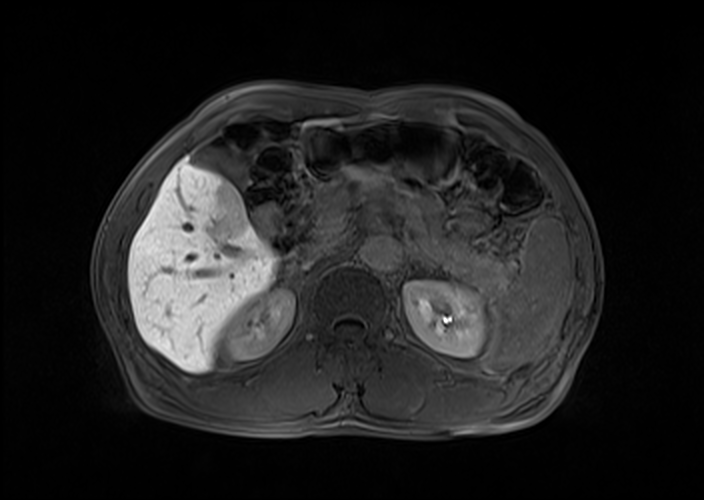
Gadoxetic acid (Gd-EOB-DTPA) enhanced liver MRI, hepatobiliary phase, axial slice.
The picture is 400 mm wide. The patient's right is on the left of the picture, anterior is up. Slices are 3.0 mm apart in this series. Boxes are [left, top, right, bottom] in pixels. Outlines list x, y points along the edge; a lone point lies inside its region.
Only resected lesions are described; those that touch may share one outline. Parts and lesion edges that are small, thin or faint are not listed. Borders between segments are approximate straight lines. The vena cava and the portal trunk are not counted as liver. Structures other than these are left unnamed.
Liver: [128, 156, 275, 371]. The spleen lies at [494, 220, 567, 365]. Right paraspinal muscle group (erector spinae): [192, 354, 341, 415]. Left paraspinal muscle group (erector spinae): [354, 354, 499, 417].
This slice passes through no resected lesion.